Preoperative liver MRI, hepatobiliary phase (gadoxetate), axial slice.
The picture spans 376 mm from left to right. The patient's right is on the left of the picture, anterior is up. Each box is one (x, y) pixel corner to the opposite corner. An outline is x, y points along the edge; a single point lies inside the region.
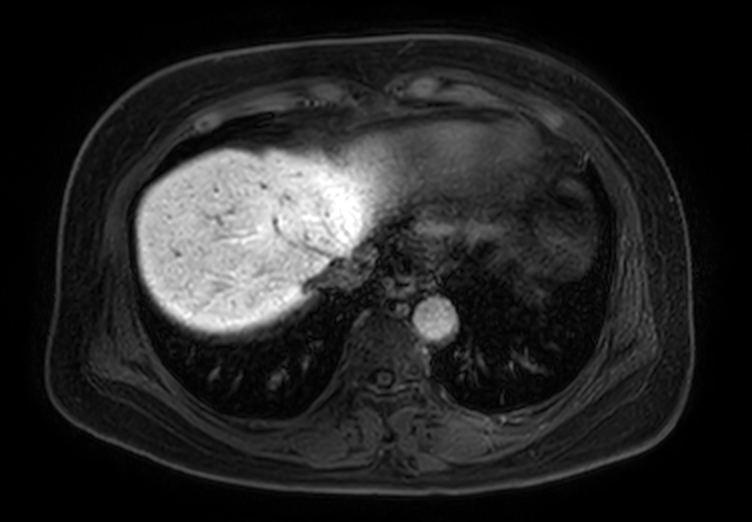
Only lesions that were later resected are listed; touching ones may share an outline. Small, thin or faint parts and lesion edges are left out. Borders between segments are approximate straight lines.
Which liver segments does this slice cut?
Couinaud segments II, IV, VII and VIII.
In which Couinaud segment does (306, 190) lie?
Couinaud segment IV.
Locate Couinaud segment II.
Outline 368,144 379,144 383,148 387,177 381,201 373,210 365,229 354,239 338,158 345,160 350,152.